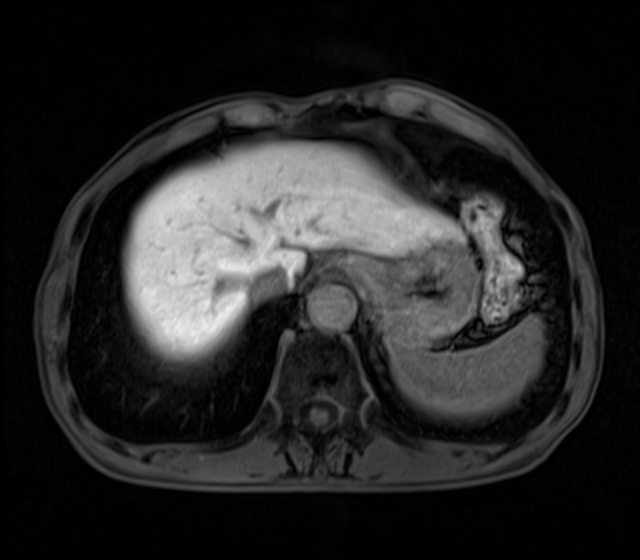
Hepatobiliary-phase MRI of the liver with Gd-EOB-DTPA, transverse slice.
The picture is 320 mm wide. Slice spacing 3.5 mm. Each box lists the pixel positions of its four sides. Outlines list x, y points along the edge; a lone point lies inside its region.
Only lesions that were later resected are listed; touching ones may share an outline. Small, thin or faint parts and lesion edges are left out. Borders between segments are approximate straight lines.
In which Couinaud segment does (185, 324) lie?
Segment VII.
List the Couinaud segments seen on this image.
Segments I, II, IV, VII and VIII.
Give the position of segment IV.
Outline (258, 146) (265, 148) (267, 158) (269, 213) (277, 246) (267, 255) (150, 197) (158, 186) (188, 168).
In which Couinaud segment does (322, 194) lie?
Segment II.
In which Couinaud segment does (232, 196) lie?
Segment IV.